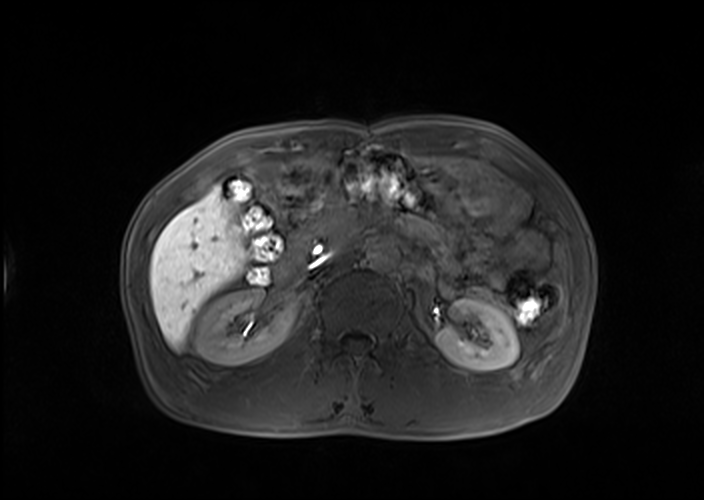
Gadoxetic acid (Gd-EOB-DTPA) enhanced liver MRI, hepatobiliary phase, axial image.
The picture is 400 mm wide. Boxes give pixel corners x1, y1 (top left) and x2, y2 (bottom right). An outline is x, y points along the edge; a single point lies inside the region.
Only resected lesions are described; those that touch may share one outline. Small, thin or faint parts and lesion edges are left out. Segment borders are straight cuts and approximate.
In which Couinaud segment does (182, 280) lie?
Segment VI.
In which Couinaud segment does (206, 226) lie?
Segment V.
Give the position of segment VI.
Outline 162,230 237,274 231,283 216,289 193,316 185,345 179,353 174,353 166,343 152,307 148,266.
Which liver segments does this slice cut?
Segments V and VI.